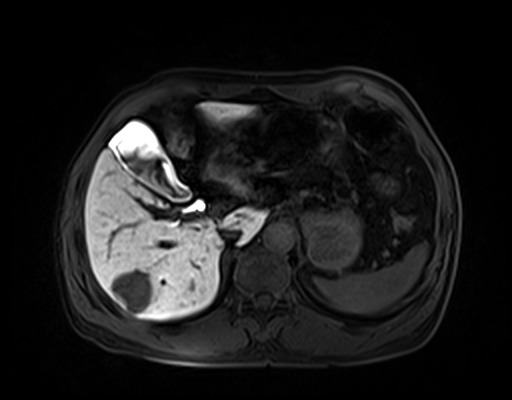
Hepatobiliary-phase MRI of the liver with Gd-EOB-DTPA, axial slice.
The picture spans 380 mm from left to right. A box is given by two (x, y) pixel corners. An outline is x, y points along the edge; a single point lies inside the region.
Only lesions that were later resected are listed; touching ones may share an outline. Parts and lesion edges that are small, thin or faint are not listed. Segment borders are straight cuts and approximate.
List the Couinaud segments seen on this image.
Couinaud segments I, III, V and VI.
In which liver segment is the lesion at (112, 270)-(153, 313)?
Couinaud segment VI.
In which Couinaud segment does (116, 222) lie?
Couinaud segment V.
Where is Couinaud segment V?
Outline (104, 150) (111, 154) (134, 184) (151, 196) (151, 203) (146, 203) (139, 197) (137, 201) (154, 220) (165, 220) (176, 226) (211, 224) (213, 233) (90, 259) (84, 215) (86, 194) (96, 162).